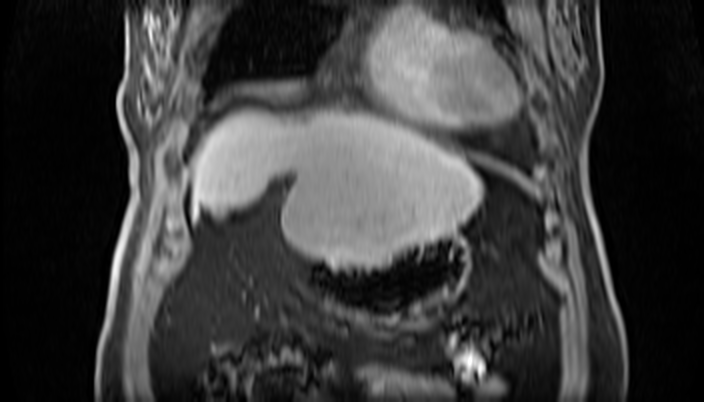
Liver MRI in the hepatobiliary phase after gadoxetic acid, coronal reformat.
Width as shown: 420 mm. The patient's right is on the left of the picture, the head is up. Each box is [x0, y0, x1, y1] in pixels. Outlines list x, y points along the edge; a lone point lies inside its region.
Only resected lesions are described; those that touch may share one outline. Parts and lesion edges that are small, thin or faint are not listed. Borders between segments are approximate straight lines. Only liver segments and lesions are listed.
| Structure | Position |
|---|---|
| S2 | outline 324,111 377,116 387,126 404,124 396,116 425,121 424,125 406,125 405,129 449,156 460,156 465,166 473,167 473,175 296,175 308,164 312,152 322,149 330,126 316,116 |
| S3 | outline 298,176 476,176 483,182 483,199 454,235 444,231 410,250 383,255 380,260 317,260 296,245 289,245 282,234 282,207 |
| S4 | outline 240,106 273,121 323,111 315,119 329,129 303,169 275,175 260,200 248,205 215,200 202,210 202,192 192,180 196,152 216,121 |
| S5 | outline 192,181 196,181 197,182 195,189 197,191 201,192 201,210 199,212 194,225 192,224 190,219 192,214 192,207 190,204 192,199 |
No resected lesion lies on this slice.